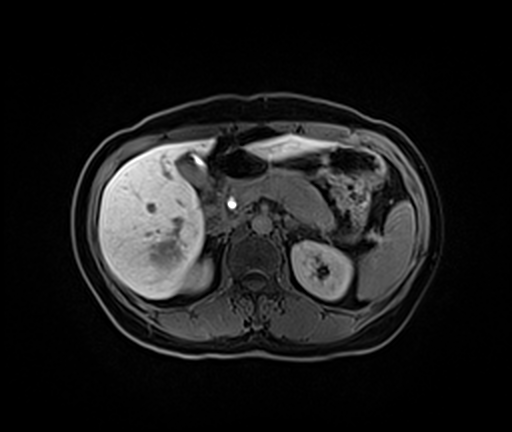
Gd-EOB-DTPA MRI, hepatobiliary phase, before liver resection, transverse slice.
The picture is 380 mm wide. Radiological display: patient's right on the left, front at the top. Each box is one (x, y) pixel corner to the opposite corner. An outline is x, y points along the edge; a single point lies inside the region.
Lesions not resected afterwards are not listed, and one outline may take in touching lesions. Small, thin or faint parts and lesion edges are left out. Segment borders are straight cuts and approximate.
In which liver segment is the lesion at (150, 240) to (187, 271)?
Segment VI.
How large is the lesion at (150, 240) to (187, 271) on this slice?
About 29 mm.
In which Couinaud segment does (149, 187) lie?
Segment V.
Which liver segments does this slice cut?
Segments III, IV, V and VI.
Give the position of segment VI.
Outline 100,218 203,224 201,247 187,268 181,287 167,297 146,297 126,285 112,271 104,257 100,245.
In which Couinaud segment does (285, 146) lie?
Segment III.